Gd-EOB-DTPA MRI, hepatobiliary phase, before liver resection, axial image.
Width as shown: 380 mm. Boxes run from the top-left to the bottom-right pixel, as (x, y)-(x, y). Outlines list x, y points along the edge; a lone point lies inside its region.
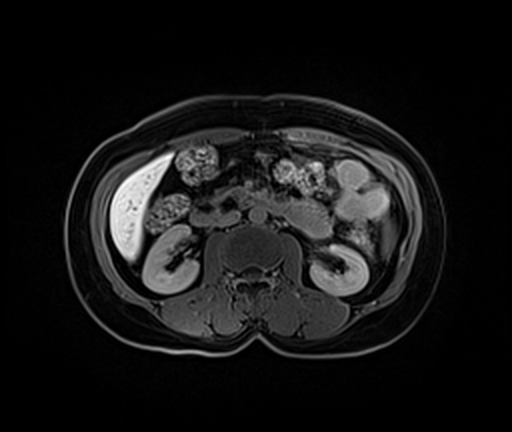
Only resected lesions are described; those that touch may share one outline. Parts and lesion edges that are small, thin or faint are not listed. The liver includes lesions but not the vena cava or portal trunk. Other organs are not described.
On this slice:
- Liver: outline (162, 156) (169, 156) (169, 163) (145, 200) (141, 210) (139, 249) (133, 259) (128, 259) (120, 253) (112, 237) (112, 200) (118, 188) (134, 172)
- Spleen: outline (388, 220) (391, 220) (393, 222) (393, 239) (391, 240) (391, 245) (389, 246) (389, 249) (387, 251) (384, 251) (382, 249) (382, 240) (384, 239) (384, 226) (386, 225) (386, 222)
- Right paraspinal muscle group: outline (204, 292) (227, 292) (234, 302) (240, 296) (245, 296) (251, 306) (249, 319) (246, 317) (235, 333) (224, 333) (217, 329) (212, 329) (209, 333) (194, 333) (166, 319) (164, 306) (170, 300) (189, 300) (192, 296)
- Left paraspinal muscle group: outline (284, 292) (291, 292) (322, 306) (347, 306) (347, 317) (339, 329) (329, 335) (308, 337) (304, 333) (306, 326) (303, 323) (289, 335) (280, 335) (270, 329) (262, 315) (262, 298) (277, 298)